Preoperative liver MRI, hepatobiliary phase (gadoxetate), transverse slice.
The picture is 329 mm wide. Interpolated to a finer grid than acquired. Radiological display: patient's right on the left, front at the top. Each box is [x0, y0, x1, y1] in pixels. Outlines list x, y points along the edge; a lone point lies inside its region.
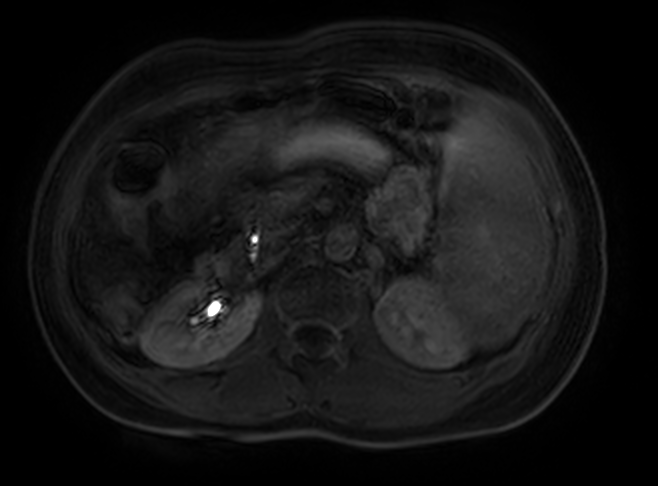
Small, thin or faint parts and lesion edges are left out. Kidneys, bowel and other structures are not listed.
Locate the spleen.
The spleen occupies outline 472,114 491,118 500,130 517,140 529,158 539,188 545,230 545,273 541,283 521,321 497,343 486,343 476,337 440,273 446,140 456,122.